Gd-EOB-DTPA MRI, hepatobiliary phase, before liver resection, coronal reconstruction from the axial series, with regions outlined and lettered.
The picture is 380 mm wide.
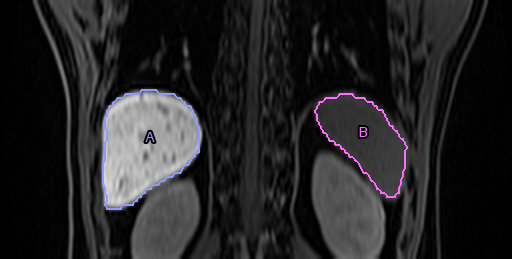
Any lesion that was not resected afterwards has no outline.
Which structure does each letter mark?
A: liver
B: spleen